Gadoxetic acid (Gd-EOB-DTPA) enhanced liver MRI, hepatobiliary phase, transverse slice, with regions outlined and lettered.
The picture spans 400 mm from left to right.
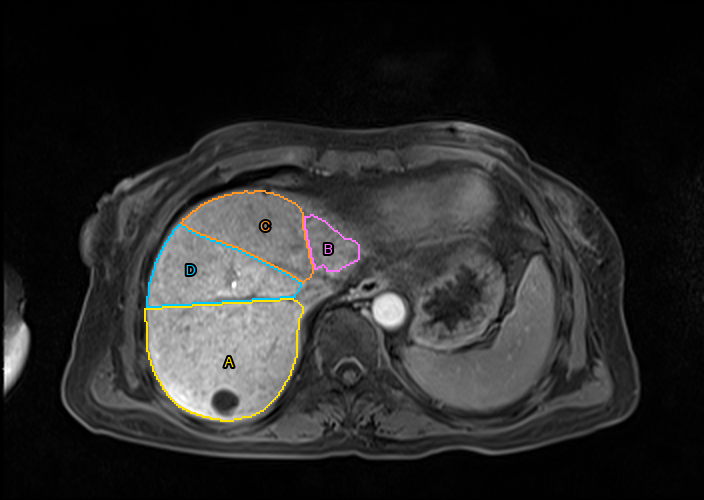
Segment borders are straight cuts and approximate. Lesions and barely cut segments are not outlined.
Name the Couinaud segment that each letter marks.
A: segment 7
B: segment 2
C: segment 4
D: segment 8